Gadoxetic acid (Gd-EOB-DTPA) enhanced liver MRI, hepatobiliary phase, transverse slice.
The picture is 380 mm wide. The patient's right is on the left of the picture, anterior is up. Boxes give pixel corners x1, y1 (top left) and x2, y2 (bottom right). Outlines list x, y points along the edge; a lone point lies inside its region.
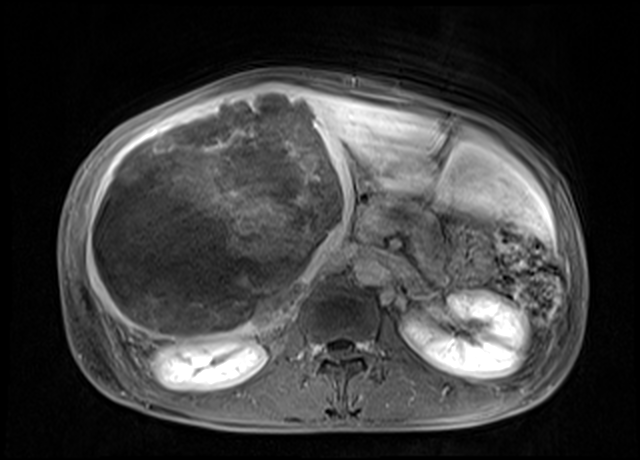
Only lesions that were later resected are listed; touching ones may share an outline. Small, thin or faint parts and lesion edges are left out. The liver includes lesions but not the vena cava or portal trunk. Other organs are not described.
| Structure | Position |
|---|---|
| liver | outline 256,82 289,82 437,118 443,129 429,152 436,168 458,130 489,134 535,174 557,224 559,249 519,221 440,207 429,189 386,195 360,175 348,153 353,205 347,241 321,266 289,319 203,343 140,335 108,313 90,287 88,224 102,178 116,154 156,124 |
| right paraspinal muscle group | (284, 398) |
| left paraspinal muscle group | (404, 397) |
| hepatic lesion | outline 266,90 292,106 303,96 313,110 345,215 311,256 305,293 273,327 152,335 116,307 92,261 94,214 112,170 146,138 228,100 243,98 253,112; 169 mm across on this slice; hypointense relative to the liver |